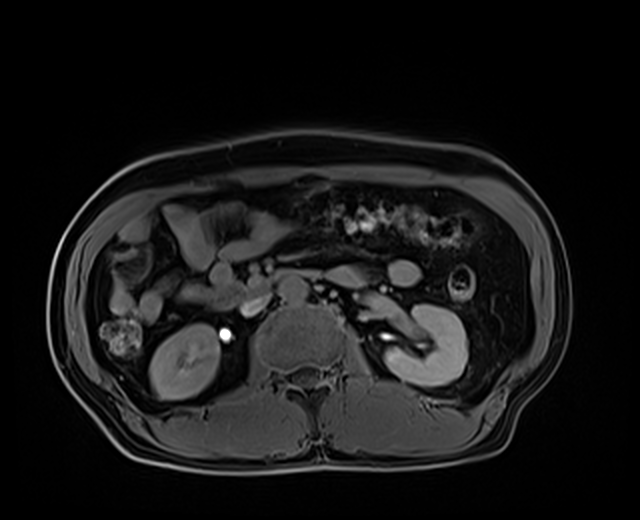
Gadoxetic acid (Gd-EOB-DTPA) enhanced liver MRI, hepatobiliary phase, axial slice.
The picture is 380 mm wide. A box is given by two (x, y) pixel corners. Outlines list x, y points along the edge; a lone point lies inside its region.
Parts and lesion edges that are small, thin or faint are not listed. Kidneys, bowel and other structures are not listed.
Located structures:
- Right paraspinal muscle group: (168, 400)-(303, 457)
- Left paraspinal muscle group: (316, 386)-(467, 455)